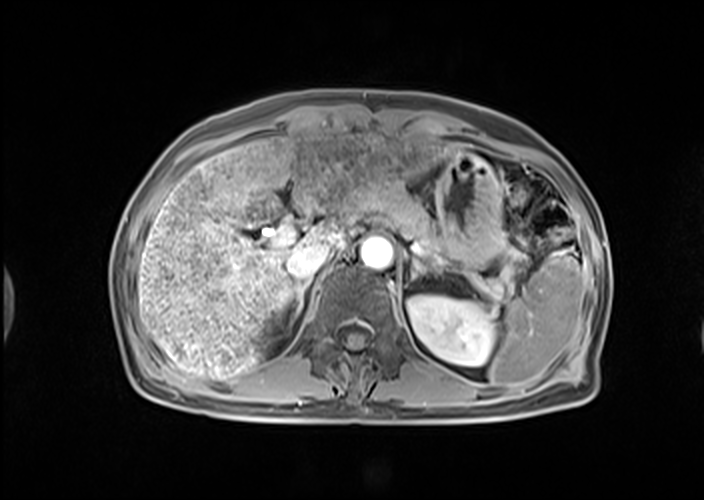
Gd-EOB-DTPA MRI, hepatobiliary phase, before liver resection, axial image.
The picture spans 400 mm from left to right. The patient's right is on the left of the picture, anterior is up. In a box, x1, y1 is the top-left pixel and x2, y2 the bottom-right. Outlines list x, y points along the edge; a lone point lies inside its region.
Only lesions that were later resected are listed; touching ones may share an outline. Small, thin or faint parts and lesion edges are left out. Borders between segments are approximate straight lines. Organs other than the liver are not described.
Segment 1: (325, 234). Segment 3 is seen at (332, 169). Segment 4: (239, 185). Segment 5 lies at (189, 248). Segment 6 lies at (212, 332). Focal liver lesion: x1=212 y1=136 x2=291 y2=193, in segment 4, 48 mm across on this slice.